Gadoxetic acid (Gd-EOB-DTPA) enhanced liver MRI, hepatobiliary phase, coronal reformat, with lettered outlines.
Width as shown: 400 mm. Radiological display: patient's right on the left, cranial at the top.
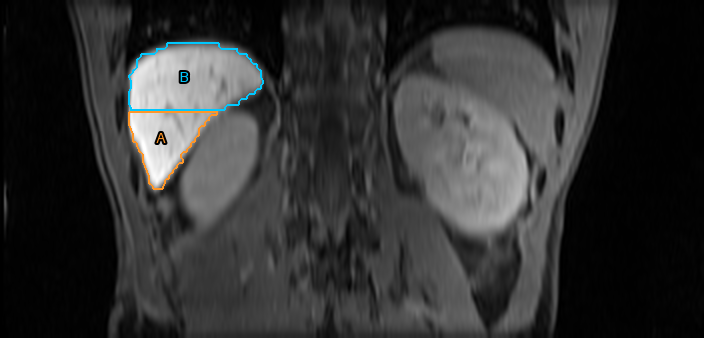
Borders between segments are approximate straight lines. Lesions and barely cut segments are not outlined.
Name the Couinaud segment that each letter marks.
A: S6
B: S7